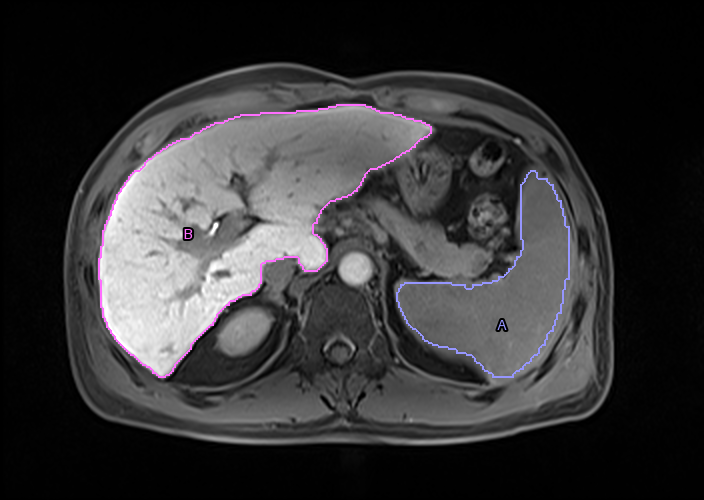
Liver MRI in the hepatobiliary phase after gadoxetic acid, axial slice, with lettered outlines.
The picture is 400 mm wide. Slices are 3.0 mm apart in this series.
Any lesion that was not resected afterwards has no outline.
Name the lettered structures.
A: spleen
B: liver